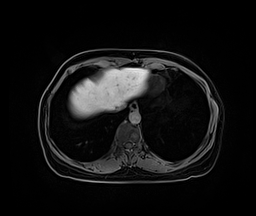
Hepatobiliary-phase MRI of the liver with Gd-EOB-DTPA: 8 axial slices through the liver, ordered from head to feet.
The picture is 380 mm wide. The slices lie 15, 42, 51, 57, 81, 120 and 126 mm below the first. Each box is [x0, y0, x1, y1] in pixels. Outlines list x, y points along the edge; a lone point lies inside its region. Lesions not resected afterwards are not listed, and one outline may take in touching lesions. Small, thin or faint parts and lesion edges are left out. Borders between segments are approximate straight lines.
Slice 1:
Cuts S2, S4, S7 and S8.
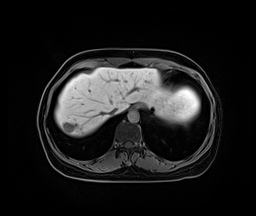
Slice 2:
Cuts S1, S2, S4, S7 and S8. Liver lesion at [62, 118, 83, 133], located in S7, longest diameter 34 mm here.
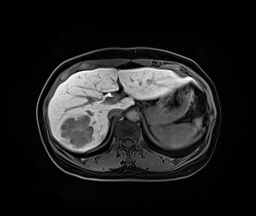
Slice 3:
Cuts S1, S3, S4, S7 and S8. Liver lesion at [61, 115, 94, 147] and [100, 134, 104, 140], located in S7, 53 mm across on this slice (largest piece), hypointense to the surrounding liver.
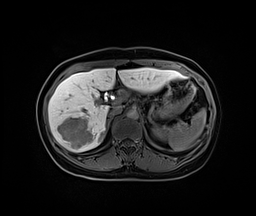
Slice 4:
Cuts S3, S4, S5 and S6. Liver lesion at [57, 116, 104, 149], lying in S6, 72 mm across on this slice, darker than the surrounding parenchyma.
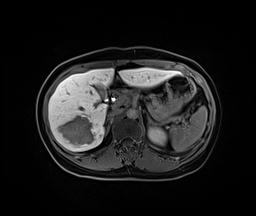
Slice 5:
Cuts S3, S4, S5 and S6. Liver lesion at [57, 114, 95, 145] and [99, 134, 102, 137], in S6, measuring 60 mm on this slice (largest piece), darker than the surrounding parenchyma.
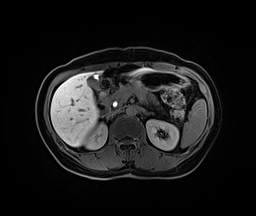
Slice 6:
Cuts S3, S5 and S6.
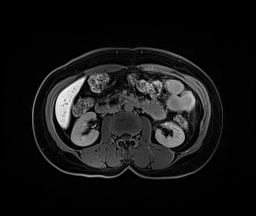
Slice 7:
Cuts the liver.
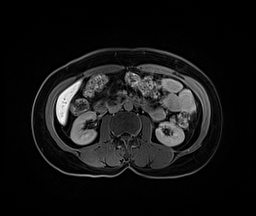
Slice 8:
Cuts the liver.
Summary: liver lesion in S6 and S7, up to 72 mm across; later resected.